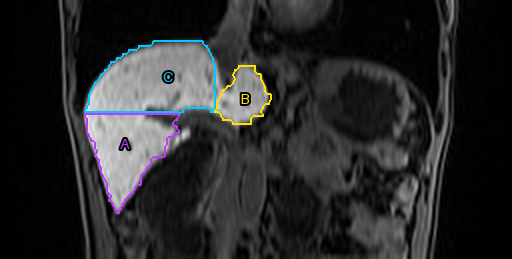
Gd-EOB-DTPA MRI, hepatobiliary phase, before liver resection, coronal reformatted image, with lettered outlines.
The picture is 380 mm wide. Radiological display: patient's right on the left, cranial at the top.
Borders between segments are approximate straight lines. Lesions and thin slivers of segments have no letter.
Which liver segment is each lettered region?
A: segment V (right anterior section, inferior)
B: segment I (caudate lobe)
C: segment VIII (right anterior section, superior)